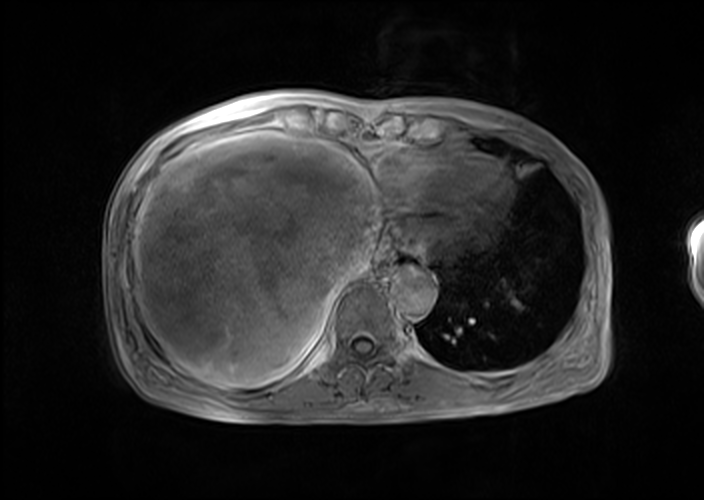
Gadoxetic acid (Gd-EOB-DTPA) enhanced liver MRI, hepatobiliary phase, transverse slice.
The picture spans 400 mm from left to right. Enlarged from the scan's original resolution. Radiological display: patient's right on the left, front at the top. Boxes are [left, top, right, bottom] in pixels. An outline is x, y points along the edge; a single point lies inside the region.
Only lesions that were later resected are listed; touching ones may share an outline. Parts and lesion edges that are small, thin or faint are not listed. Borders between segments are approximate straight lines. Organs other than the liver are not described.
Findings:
- S4: outline 262,130 315,134 326,142 341,146 363,168 379,196 379,231 369,255
- S7: outline 326,288 335,288 335,291 307,347 285,369 243,385 210,379 188,367 168,349 148,317 148,312
- S8: outline 252,130 261,130 271,140 359,242 367,254 367,265 339,287 146,313 136,283 132,234 150,184 176,156 212,140
- Liver lesion: outline 272,130 307,132 339,146 367,182 375,231 363,261 333,290 325,315 303,347 259,381 228,381 184,359 156,325 142,291 138,232 144,208 174,160 214,142; located in S8, partly also S7 and S4; longest diameter 149 mm here